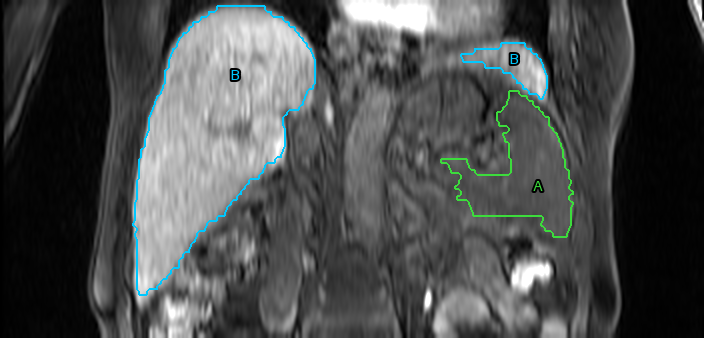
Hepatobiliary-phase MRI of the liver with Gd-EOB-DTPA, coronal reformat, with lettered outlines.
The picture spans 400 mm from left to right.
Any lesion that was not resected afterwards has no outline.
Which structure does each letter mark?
A: spleen
B: liver